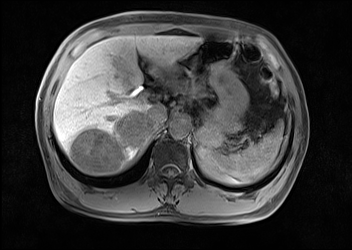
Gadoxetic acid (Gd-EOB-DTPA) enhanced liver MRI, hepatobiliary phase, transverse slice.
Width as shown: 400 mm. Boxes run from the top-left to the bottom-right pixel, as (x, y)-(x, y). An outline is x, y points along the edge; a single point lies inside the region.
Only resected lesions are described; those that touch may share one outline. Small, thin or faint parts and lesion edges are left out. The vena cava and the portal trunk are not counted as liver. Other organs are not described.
The liver lies at outline (149, 35) (197, 37) (202, 41) (168, 66) (157, 65) (138, 50) (136, 52) (142, 80) (129, 88) (128, 95) (136, 102) (148, 106) (146, 113) (161, 125) (119, 169) (106, 173) (86, 172) (72, 161) (58, 138) (54, 109) (60, 89) (73, 63) (93, 45) (113, 37). Spleen: outline (280, 120) (284, 125) (280, 143) (271, 164) (265, 169) (262, 175) (251, 180) (241, 180) (224, 171) (223, 166) (216, 158) (226, 157) (229, 154) (243, 154) (247, 150) (262, 144) (265, 135) (273, 131). Lesion: outline (134, 111) (146, 113) (149, 117) (154, 120) (156, 128) (122, 167) (106, 173) (90, 173) (83, 170) (72, 161) (70, 156) (71, 145) (80, 132) (89, 128) (101, 128) (112, 134) (115, 122), measuring 105 mm on this slice, hypointense to the surrounding liver.